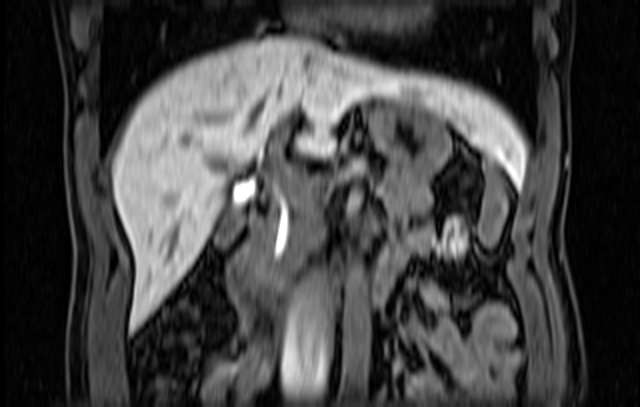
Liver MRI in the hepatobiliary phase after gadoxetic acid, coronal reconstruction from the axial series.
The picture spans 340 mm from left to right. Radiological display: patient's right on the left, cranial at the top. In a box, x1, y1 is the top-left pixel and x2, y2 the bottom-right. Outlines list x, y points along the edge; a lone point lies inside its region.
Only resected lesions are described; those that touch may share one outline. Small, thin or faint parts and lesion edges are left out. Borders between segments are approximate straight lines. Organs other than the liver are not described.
Anatomy and findings:
- Segment I: (315, 142)
- Segment II: (333, 82)
- Segment III: (500, 137)
- Segment IV: (289, 59)
- Segment V: (168, 210)
- Segment VIII: (209, 112)